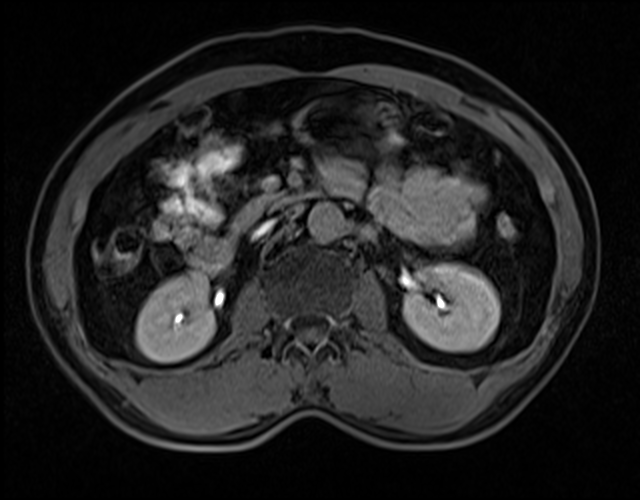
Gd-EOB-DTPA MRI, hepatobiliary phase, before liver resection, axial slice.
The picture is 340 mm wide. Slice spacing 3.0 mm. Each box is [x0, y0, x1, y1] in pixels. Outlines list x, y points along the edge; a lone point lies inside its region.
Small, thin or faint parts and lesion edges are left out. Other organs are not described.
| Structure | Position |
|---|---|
| right paraspinal muscle group (erector spinae) | [140, 354, 307, 433] |
| left paraspinal muscle group (erector spinae) | [320, 352, 477, 431] |